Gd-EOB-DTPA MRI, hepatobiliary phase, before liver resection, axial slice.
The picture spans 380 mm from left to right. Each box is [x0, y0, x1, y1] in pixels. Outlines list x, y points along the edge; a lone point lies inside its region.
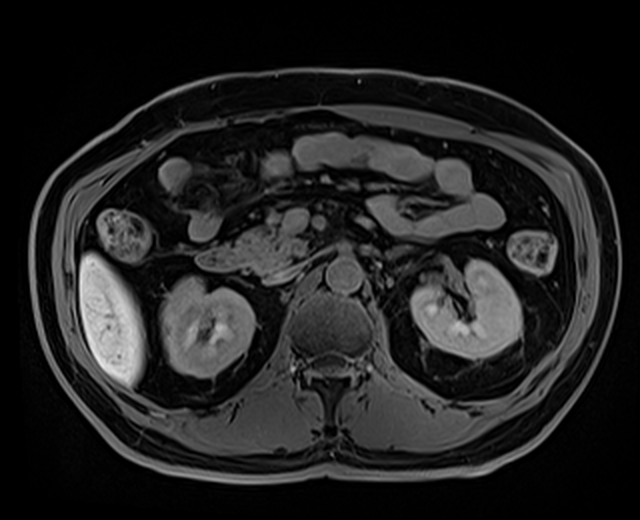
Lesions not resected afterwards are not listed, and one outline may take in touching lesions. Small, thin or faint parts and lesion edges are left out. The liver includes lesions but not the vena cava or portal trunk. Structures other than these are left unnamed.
The liver occupies outline 86,256 99,258 115,276 129,296 137,316 141,334 141,367 131,383 110,375 98,363 90,347 80,305 80,266. The right paraspinal muscle group (erector spinae) is seen at outline 278,382 317,392 321,398 323,421 317,431 309,432 313,441 307,447 288,451 278,445 271,453 238,453 204,445 188,435 186,426 192,420 235,410 250,396. The left paraspinal muscle group (erector spinae) is seen at outline 374,380 403,392 428,410 463,412 475,420 475,425 453,441 419,451 364,447 342,427 340,408 346,394.
No lesion that was later resected is cut by this slice.